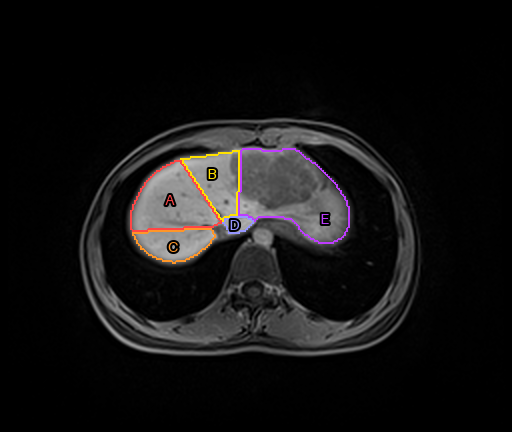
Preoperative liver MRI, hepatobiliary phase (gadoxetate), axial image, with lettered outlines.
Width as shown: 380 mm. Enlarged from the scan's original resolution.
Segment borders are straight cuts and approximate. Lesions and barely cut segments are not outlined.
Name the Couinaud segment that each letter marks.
A: segment VIII (right anterior section, superior)
B: segment IV (left medial section)
C: segment VII (right posterior section, superior)
D: segment I (caudate lobe)
E: segment II (left lateral section, superior)